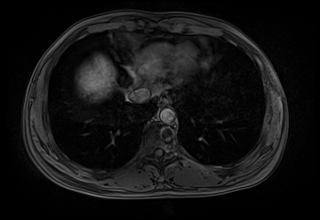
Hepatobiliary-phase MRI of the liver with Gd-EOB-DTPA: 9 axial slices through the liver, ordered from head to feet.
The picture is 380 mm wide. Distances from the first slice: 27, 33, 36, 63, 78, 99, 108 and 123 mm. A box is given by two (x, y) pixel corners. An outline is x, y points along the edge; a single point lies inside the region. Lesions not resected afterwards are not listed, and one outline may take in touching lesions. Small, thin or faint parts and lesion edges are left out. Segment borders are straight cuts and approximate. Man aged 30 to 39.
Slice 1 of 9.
Shows Couinaud segment VIII.
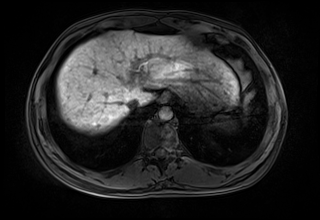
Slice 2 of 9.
Shows Couinaud segments I, II, IV, VII and VIII.
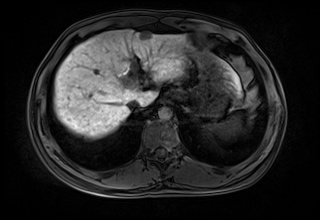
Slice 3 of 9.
Shows Couinaud segments I, III, IV, VII and VIII. Hepatic lesion at (139, 31)-(152, 40), located in Couinaud segment III, longest diameter 17 mm here, hypointense relative to the liver.
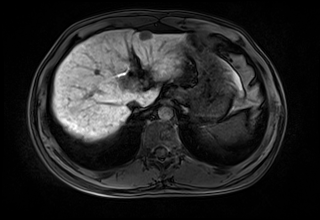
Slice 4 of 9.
Shows Couinaud segments I, III, IV, VII and VIII. Hepatic lesion at (139, 31)-(152, 40), in Couinaud segment III, longest diameter 17 mm here, hypointense to the surrounding liver.
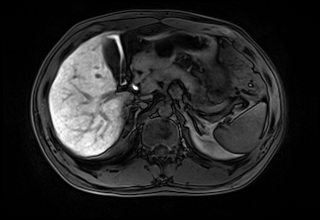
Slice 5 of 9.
Shows Couinaud segments V and VI.
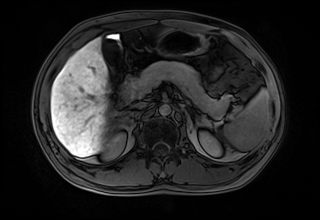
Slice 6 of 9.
Shows Couinaud segments V and VI.
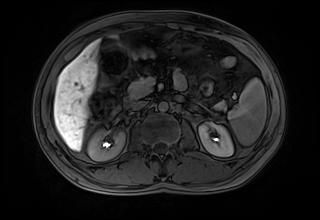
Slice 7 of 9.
Shows Couinaud segments V and VI.
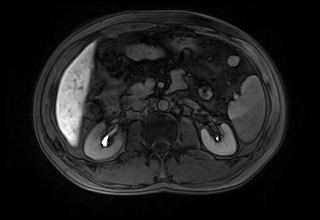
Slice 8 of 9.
Shows Couinaud segments V and VI.
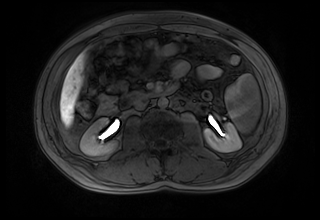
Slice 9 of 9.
Shows the liver.
Summary: hepatic lesion in Couinaud segment III, up to 17 mm across; later resected. Pathology after resection: hepatocellular carcinoma. Non-tumoral liver on pathology: fibrosis or cirrhosis.